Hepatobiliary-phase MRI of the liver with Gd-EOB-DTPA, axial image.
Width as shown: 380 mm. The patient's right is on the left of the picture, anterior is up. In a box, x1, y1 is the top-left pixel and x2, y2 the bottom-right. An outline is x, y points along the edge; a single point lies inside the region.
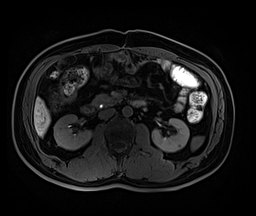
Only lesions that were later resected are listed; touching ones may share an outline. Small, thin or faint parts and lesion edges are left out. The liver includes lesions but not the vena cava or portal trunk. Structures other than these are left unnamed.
The liver occupies outline 37,98 39,98 43,102 49,116 48,125 42,135 38,134 34,123 34,108. The spleen occupies outline 200,136 203,136 203,137 204,138 203,139 203,141 198,146 197,146 195,149 192,149 192,142 193,141 193,138 194,138 195,137 199,137. The right paraspinal muscle group (erector spinae) lies at outline 101,149 102,149 113,161 115,161 115,168 112,175 110,175 108,177 97,177 96,179 78,179 74,178 68,173 68,165 74,159 85,159 90,157 93,154 96,154. The left paraspinal muscle group (erector spinae) is seen at outline 138,151 144,151 148,154 149,158 152,156 152,153 154,153 158,157 170,161 173,164 173,172 171,176 164,179 150,179 146,177 132,178 126,176 123,161 136,154.